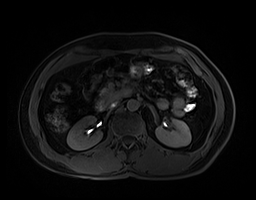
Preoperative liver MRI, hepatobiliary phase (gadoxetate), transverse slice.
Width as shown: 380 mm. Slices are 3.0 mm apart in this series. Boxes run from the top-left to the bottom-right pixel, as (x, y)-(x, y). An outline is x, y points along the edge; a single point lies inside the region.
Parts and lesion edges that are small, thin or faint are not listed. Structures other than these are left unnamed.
The right back muscle group (paraspinal) lies at (71, 148)-(127, 172). The left back muscle group (paraspinal) lies at (132, 147)-(189, 173).